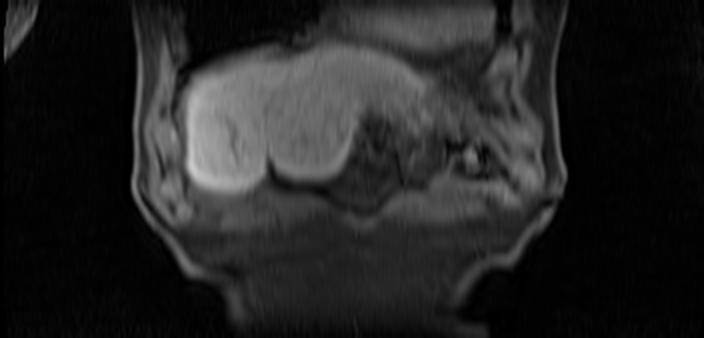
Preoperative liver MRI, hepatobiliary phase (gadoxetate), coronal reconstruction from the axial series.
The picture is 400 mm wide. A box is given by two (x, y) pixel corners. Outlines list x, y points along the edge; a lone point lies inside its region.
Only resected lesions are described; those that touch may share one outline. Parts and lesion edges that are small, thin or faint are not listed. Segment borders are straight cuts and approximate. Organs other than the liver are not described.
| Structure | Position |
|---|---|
| segment II | (338, 71) |
| segment III | (316, 135) |
| segment IV | (234, 119) |